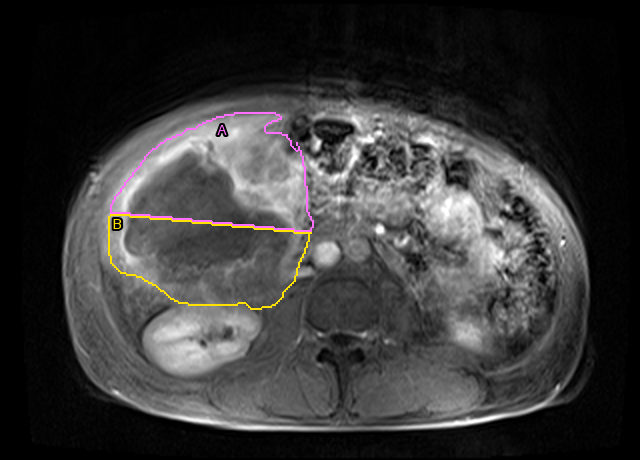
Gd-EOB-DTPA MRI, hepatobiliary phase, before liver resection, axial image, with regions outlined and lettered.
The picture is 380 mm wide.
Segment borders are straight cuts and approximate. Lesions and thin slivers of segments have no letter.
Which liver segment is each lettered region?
A: segment V
B: segment VI